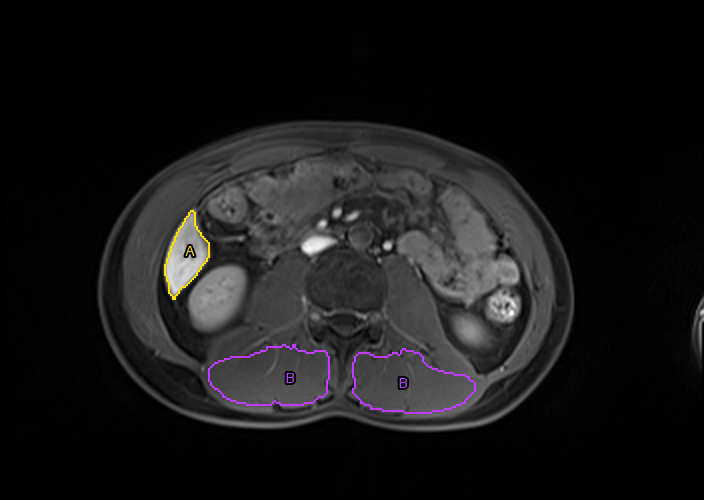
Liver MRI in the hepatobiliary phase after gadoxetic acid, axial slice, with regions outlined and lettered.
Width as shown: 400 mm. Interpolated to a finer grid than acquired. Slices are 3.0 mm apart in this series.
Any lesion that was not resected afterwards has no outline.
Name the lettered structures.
A: liver
B: paraspinal muscle group